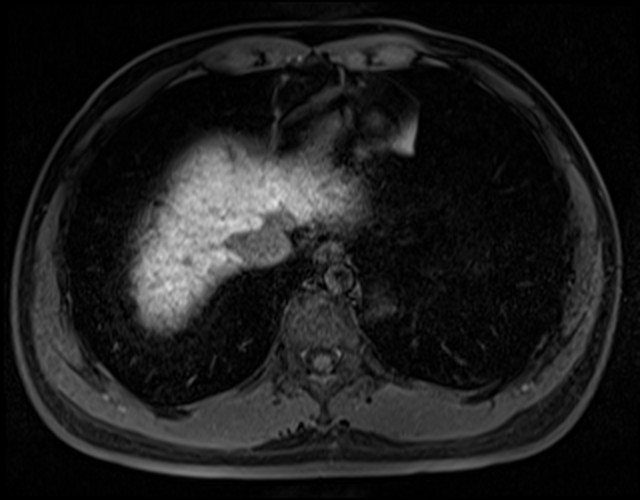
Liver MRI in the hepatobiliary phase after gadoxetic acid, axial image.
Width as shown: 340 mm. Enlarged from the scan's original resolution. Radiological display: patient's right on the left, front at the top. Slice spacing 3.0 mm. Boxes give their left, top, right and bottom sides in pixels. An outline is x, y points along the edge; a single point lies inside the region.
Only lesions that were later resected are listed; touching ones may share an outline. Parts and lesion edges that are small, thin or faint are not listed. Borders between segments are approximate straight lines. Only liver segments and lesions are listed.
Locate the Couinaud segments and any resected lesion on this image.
Segment II: left=294, top=166, right=347, bottom=225. Segment IV occupies outline (208, 142) (223, 142) (254, 160) (293, 166) (297, 170) (293, 225) (287, 229) (272, 227) (226, 185) (194, 153) (198, 146). Segment VII occupies left=134, top=244, right=237, bottom=325. Segment VIII is seen at outline (188, 154) (195, 154) (265, 225) (240, 233) (231, 243) (142, 247) (140, 230) (148, 214) (168, 191) (176, 166).